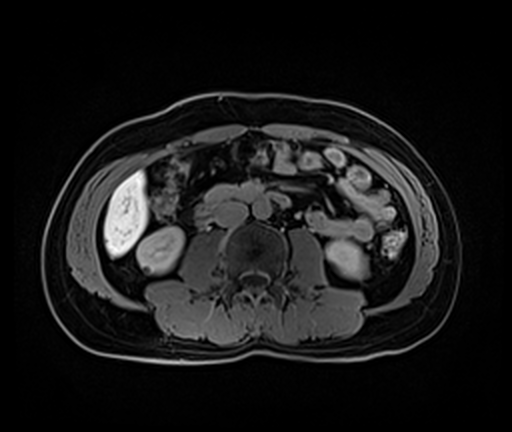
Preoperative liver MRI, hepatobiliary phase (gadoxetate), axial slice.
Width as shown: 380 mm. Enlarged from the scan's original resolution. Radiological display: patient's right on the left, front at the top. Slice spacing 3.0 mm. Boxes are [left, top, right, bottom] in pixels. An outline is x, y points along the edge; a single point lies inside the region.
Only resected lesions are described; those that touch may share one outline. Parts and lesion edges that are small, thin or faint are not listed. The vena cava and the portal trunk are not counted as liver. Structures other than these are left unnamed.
The liver is seen at outline 136,172 141,172 143,176 145,225 129,249 114,255 108,251 104,235 110,200 118,186. Right paraspinal musculature: outline 194,298 211,300 221,304 224,310 234,302 245,302 253,310 253,325 246,327 245,333 233,343 212,343 205,337 176,339 166,335 156,323 156,310 174,302 191,302. The left paraspinal musculature lies at outline 296,300 309,300 315,302 316,306 349,308 361,314 363,325 349,337 304,337 295,343 280,343 270,339 262,329 258,308 264,302 269,302 270,306 283,314 286,306.